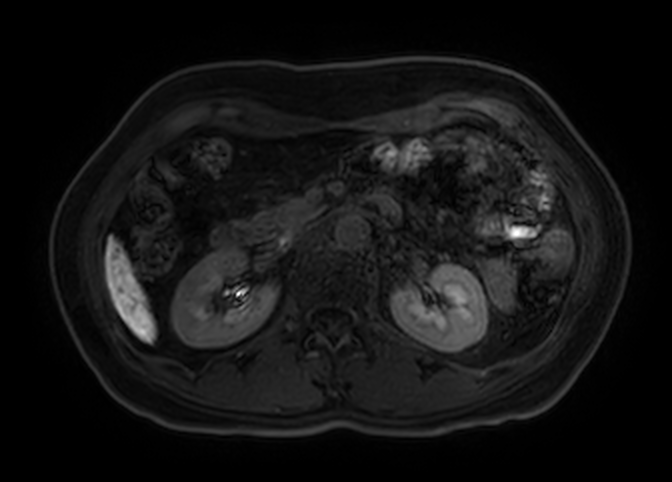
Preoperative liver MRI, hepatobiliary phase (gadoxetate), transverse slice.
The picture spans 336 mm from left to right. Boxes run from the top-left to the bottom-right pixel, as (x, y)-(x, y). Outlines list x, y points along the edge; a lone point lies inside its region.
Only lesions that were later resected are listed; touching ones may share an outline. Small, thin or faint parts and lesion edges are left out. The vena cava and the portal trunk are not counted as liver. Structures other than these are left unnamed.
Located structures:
- Liver: outline (110, 242) (125, 256) (131, 277) (143, 296) (143, 305) (153, 324) (153, 337) (149, 341) (142, 339) (126, 323) (114, 303) (106, 273) (106, 250)
No lesion that was later resected is cut by this slice.